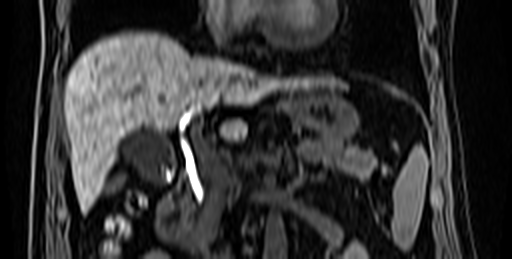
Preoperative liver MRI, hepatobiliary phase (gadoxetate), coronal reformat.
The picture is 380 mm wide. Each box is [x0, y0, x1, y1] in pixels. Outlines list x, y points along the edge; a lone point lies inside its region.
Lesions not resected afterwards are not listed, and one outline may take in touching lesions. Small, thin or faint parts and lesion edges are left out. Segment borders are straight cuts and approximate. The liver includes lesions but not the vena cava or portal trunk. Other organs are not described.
The liver occupies outline 133,28 168,36 189,57 241,65 257,77 334,77 345,87 273,88 253,104 219,100 209,108 189,112 173,128 150,128 148,124 133,128 119,138 115,160 95,201 84,213 72,176 72,142 64,108 68,78 84,49 113,32 131,32 and outline 227,117 240,117 245,122 247,132 242,141 227,141 222,136 220,126. Spleen: outline 414,150 423,150 425,154 423,205 413,227 413,245 410,250 403,250 396,241 394,195 398,179.
This slice passes through no resected lesion.